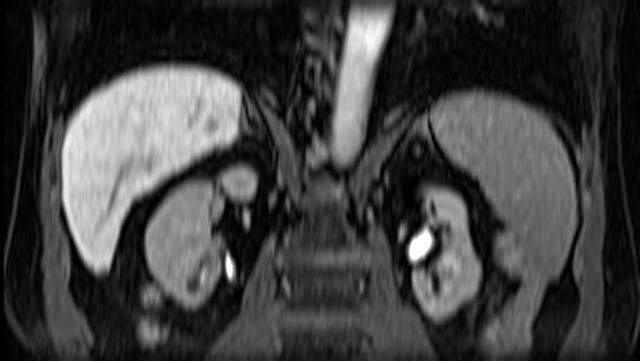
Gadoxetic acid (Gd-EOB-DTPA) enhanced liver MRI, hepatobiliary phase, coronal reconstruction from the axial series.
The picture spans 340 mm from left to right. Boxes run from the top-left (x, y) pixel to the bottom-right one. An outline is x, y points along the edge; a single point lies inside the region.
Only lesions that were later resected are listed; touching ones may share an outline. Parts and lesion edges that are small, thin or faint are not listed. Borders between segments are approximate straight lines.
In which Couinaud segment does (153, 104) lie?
Couinaud segment VII.
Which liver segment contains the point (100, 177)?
Couinaud segment VI.
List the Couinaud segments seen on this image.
Couinaud segments VI and VII.
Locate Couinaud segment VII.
(66, 68) to (239, 140).